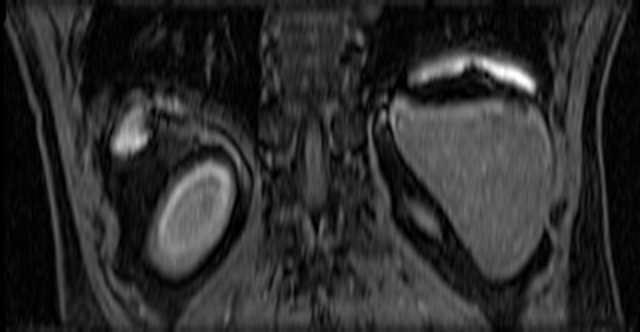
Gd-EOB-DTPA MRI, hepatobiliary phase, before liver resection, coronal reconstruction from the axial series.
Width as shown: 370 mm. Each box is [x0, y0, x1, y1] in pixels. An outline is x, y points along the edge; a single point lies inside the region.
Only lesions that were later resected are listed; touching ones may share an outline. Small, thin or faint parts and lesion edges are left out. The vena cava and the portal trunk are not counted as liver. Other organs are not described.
Located structures:
- Liver: outline 459,57 490,57 493,62 510,62 511,66 515,68 515,71 517,73 527,73 527,76 526,77 495,77 494,73 493,72 487,72 486,68 484,66 463,66 461,68 460,72 429,72 428,71 429,67 439,67 441,62 456,62
- Spleen: outline 393,104 435,114 510,109 541,125 549,156 547,190 537,203 543,216 537,219 533,247 512,274 495,279 480,268 440,198 406,159
No lesion that was later resected is cut by this slice.